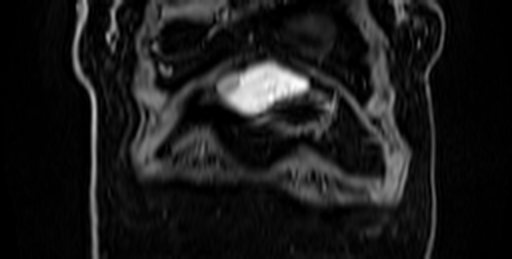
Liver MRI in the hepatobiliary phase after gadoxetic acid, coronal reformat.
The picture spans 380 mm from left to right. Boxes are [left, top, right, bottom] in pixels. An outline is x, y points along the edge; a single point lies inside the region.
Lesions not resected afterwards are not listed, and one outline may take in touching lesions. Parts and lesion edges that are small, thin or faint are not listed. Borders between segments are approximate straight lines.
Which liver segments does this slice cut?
Segments II and III.
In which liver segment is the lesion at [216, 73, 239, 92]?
Segment III, extending into segment II.
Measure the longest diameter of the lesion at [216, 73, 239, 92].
About 19 mm.
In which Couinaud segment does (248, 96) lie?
Segment III.